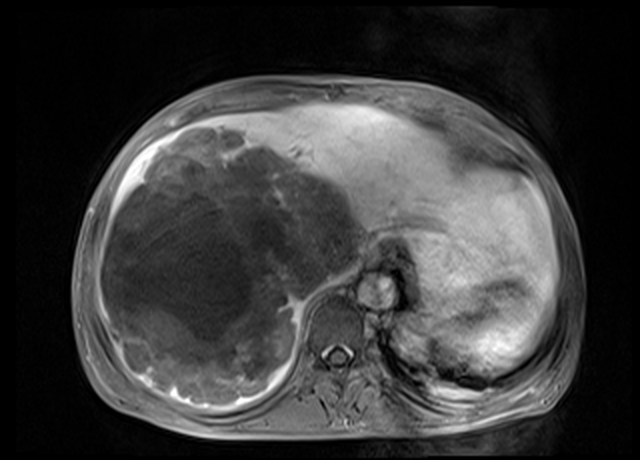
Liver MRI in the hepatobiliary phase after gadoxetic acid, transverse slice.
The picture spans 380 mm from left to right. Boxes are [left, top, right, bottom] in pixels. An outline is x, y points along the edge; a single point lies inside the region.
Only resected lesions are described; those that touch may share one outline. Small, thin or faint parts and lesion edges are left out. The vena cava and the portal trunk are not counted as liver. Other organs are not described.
Located structures:
- Liver: outline 336,100 397,112 443,132 466,162 535,180 557,252 543,339 517,363 470,367 464,342 521,320 532,290 492,281 422,311 412,210 400,209 365,234 345,279 311,296 287,369 257,399 198,407 142,385 110,341 96,295 108,204 128,164 204,120
- Focal liver lesion: box [98, 124, 365, 407]; 169 mm across on this slice; hypointense relative to the liver